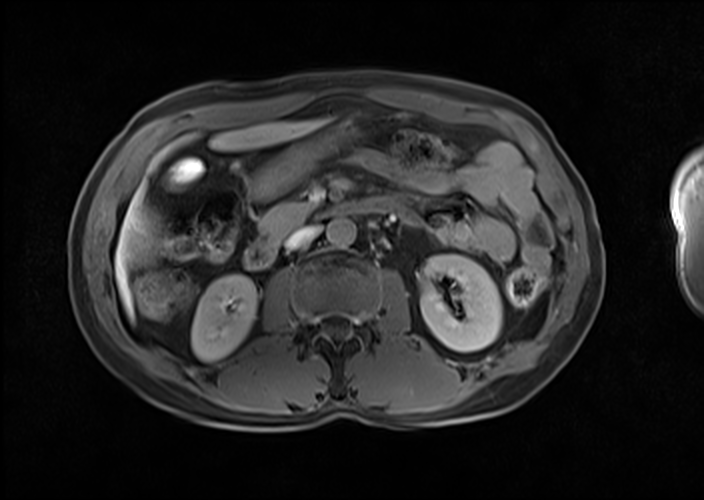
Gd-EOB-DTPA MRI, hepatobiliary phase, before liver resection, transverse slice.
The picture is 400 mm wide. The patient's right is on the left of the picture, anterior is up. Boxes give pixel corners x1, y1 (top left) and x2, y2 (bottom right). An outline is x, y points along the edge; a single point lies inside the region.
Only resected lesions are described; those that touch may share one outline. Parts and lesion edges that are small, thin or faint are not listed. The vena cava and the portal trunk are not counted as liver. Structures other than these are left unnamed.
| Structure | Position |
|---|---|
| liver | outline 188,132 197,132 197,137 182,141 157,166 155,173 149,176 149,183 145,184 147,205 163,222 163,227 157,236 159,255 147,265 132,267 129,274 135,314 135,323 132,323 120,303 114,263 122,222 148,164 166,144 and box x1=210 y1=120 x2=327 y2=151 |
| right paraspinal musculature | x1=214 y1=348 x2=327 y2=409 |
| left paraspinal musculature | x1=344 y1=344 x2=459 y2=411 |
| lesion | x1=122 y1=214 x2=163 y2=267; 33 mm across on this slice; hypointense to the surrounding liver |